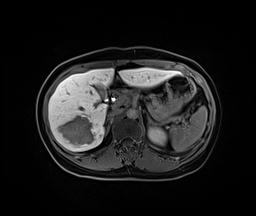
Gd-EOB-DTPA MRI, hepatobiliary phase, before liver resection, transverse slice.
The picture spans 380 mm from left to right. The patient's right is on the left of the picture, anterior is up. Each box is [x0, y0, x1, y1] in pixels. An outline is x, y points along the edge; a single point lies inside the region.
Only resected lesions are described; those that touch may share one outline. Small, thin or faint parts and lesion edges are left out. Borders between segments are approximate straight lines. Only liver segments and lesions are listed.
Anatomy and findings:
- Segment III (left lateral section, inferior): outline 137,68 152,68 166,71 176,71 177,73 151,86 131,85 127,83 119,73 122,70
- Segment IV (left medial section): outline 108,68 113,69 113,75 111,81 106,85 96,84 87,73 87,72 91,70
- Segment V (right anterior section, inferior): outline 82,73 86,73 94,83 92,86 99,96 99,99 95,104 104,104 106,106 105,112 50,109 49,101 58,85 68,77 74,74
- Segment VI (right posterior section, inferior): outline 49,109 105,113 102,124 103,134 101,141 97,145 84,150 71,150 65,147 56,139 52,132 49,121
- Liver lesion: outline 80,114 87,114 90,117 92,127 95,134 95,139 90,144 73,145 58,132 57,127 67,119 and outline 99,134 101,134 102,135 102,137 99,137; lying in segment VI; 60 mm across on this slice (largest piece); hypointense relative to the liver